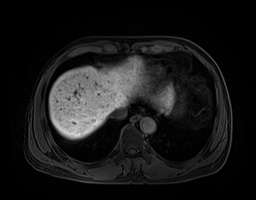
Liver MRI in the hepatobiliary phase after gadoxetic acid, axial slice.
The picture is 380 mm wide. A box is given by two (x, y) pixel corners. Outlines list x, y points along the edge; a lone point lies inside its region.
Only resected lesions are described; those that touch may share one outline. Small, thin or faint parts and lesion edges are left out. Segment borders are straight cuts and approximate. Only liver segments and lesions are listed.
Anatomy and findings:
- Segment II: outline (134, 56) (139, 57) (143, 62) (145, 75) (147, 79) (147, 88) (142, 94) (137, 94) (131, 97) (125, 105) (117, 107) (95, 68) (100, 69) (104, 67) (114, 67) (122, 64) (129, 58) and outline (169, 86) (171, 87) (172, 90) (172, 104) (168, 109) (161, 109) (154, 104) (151, 97)
- Segment IV: outline (84, 66) (91, 66) (95, 69) (116, 107) (114, 109) (111, 110) (107, 108) (58, 80) (58, 78) (65, 72)
- Segment VII: outline (101, 119) (104, 119) (96, 128) (95, 128) (88, 134) (78, 138) (69, 138) (63, 135) (56, 127) (59, 126) (94, 121) (95, 120) (100, 120)
- Segment VIII: outline (57, 80) (111, 111) (104, 118) (55, 126) (50, 117) (49, 96) (51, 89)
This slice passes through no resected lesion.